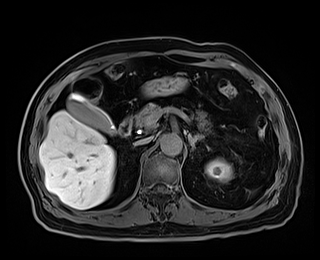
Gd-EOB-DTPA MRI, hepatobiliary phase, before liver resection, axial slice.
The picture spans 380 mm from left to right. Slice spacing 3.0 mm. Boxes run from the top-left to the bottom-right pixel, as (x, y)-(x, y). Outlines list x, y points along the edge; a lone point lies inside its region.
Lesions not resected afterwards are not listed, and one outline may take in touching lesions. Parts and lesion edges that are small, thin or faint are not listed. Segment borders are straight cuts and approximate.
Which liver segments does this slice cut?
Segments V and VI.
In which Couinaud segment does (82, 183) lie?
Segment VI.
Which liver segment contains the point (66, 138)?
Segment V.